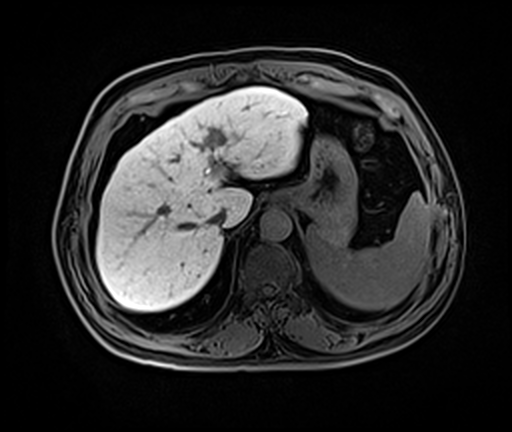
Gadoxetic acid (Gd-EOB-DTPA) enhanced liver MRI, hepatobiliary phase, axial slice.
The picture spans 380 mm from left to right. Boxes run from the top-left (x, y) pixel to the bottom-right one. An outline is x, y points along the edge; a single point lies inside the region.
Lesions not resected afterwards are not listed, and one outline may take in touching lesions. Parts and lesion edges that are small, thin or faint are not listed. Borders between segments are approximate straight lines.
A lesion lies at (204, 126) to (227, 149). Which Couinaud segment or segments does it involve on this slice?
Segment II.
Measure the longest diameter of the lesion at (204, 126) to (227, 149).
About 18 mm.
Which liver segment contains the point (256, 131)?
Segment II.
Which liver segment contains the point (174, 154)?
Segment IV.
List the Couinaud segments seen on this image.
Segments I, II, IV, VII and VIII.